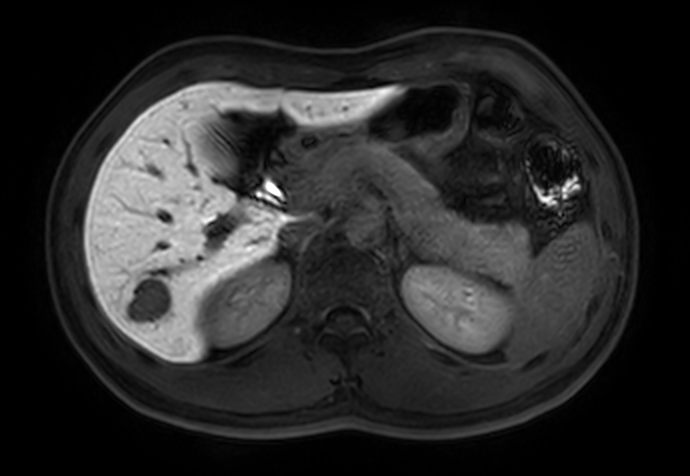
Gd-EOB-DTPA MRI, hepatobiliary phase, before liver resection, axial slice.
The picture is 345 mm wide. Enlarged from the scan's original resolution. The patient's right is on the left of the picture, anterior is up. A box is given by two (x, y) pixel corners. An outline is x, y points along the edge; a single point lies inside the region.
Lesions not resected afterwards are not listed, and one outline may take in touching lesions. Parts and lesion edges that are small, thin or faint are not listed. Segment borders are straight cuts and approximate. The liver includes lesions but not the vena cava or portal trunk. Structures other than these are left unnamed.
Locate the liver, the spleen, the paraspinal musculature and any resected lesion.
The liver occupies outline (210, 82) (278, 92) (393, 86) (397, 93) (351, 121) (306, 125) (278, 105) (226, 109) (199, 132) (203, 171) (237, 202) (205, 226) (207, 243) (223, 244) (246, 221) (246, 208) (267, 210) (279, 223) (267, 253) (203, 292) (195, 316) (201, 355) (172, 361) (104, 311) (86, 261) (86, 210) (100, 166) (132, 122). Spleen: outline (574, 226) (591, 230) (593, 283) (585, 301) (575, 310) (573, 319) (549, 341) (519, 359) (512, 359) (508, 346) (514, 341) (516, 316) (520, 315) (520, 292) (526, 289) (526, 280) (532, 277) (540, 256). The right paraspinal musculature lies at outline (288, 342) (297, 346) (304, 362) (318, 354) (335, 362) (335, 379) (329, 378) (331, 391) (327, 397) (287, 409) (240, 409) (190, 399) (182, 391) (186, 378) (239, 376) (262, 356). The left paraspinal musculature lies at outline (390, 342) (403, 342) (462, 374) (501, 378) (501, 385) (483, 401) (449, 409) (416, 411) (390, 407) (366, 391) (362, 376) (354, 371) (358, 354) (381, 358). The hepatic lesion lies at outline (142, 280) (163, 280) (171, 292) (169, 309) (153, 321) (134, 321) (128, 315) (134, 290), located in segment VI, 25 mm across on this slice, hypointense relative to the liver.